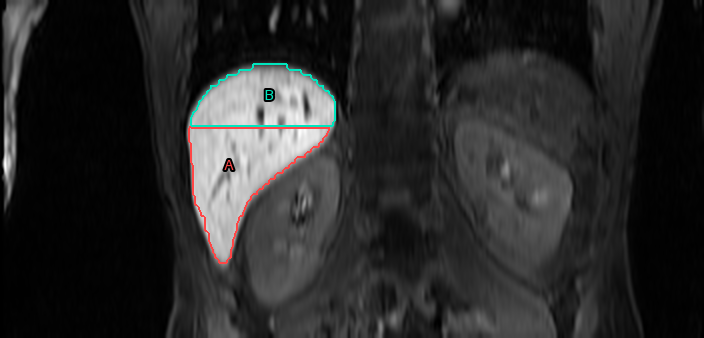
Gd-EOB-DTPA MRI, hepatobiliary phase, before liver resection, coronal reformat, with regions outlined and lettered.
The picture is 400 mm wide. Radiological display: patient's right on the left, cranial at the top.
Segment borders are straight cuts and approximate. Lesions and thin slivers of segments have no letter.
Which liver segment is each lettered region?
A: segment VI
B: segment VII